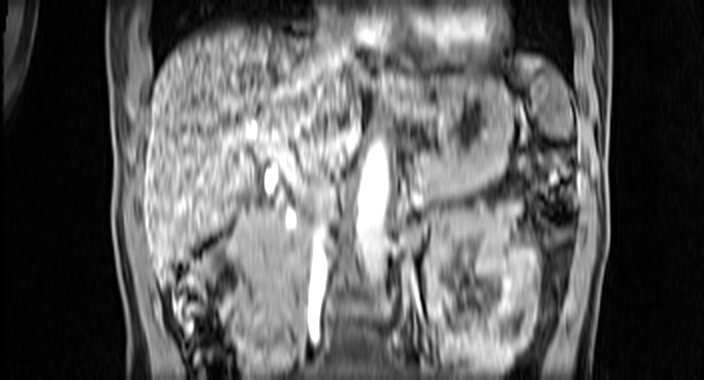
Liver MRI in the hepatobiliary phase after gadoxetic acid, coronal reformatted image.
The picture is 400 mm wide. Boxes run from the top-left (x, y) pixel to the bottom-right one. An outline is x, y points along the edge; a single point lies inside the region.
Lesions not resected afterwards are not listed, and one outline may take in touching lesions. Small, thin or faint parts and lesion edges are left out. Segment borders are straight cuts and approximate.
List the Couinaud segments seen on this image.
Couinaud segments I, IV, V and VIII.
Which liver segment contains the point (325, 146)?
Couinaud segment I.
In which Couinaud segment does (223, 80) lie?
Couinaud segment VIII.
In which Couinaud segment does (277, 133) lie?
Couinaud segment IV.